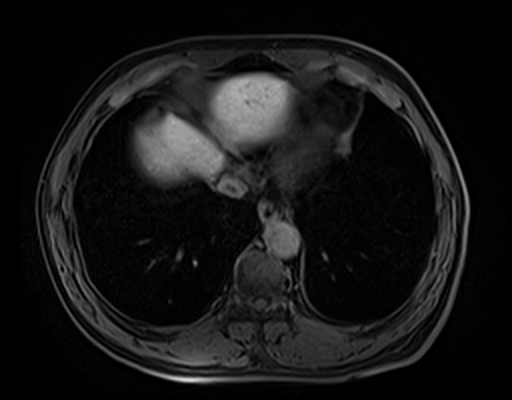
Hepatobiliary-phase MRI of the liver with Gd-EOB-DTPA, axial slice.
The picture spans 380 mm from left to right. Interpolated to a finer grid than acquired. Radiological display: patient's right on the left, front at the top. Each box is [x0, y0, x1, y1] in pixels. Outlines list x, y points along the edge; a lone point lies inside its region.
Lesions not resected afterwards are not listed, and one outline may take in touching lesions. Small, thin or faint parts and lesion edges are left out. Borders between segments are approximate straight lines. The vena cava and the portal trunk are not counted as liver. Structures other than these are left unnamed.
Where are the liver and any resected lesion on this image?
The liver occupies [136, 116, 221, 181] and [212, 74, 291, 143].
No lesion that was later resected is cut by this slice.